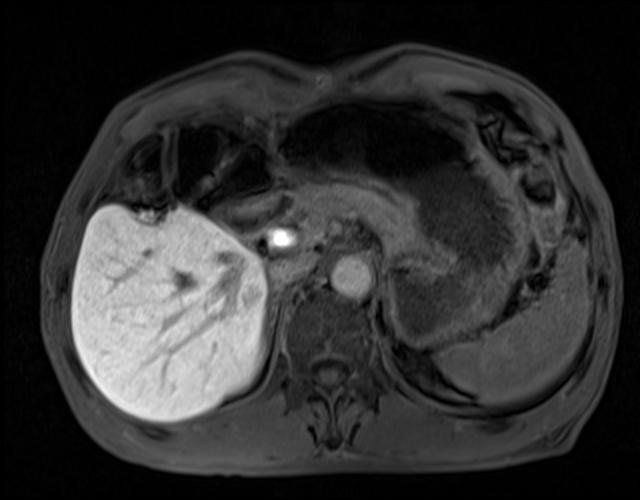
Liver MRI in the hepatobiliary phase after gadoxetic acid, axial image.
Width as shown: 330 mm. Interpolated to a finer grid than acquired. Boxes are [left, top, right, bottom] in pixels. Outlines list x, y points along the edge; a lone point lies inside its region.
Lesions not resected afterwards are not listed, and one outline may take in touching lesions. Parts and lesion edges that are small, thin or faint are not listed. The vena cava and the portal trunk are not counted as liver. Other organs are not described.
Liver: outline 106,202 129,208 148,224 159,224 174,210 189,206 259,256 263,279 269,288 263,312 261,371 247,387 222,397 199,417 146,421 126,413 94,385 78,361 70,323 72,276 88,224. The spleen lies at outline 568,240 577,242 583,254 585,317 579,343 563,369 515,399 488,399 450,379 436,356 456,344 481,344 502,324 537,308 560,273 558,254.